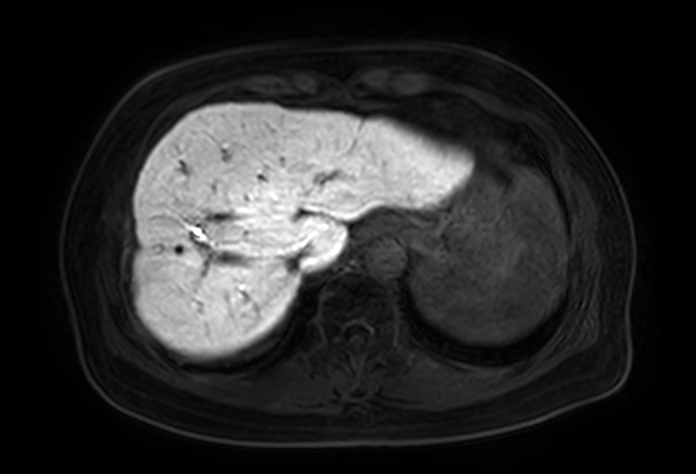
Preoperative liver MRI, hepatobiliary phase (gadoxetate), axial slice.
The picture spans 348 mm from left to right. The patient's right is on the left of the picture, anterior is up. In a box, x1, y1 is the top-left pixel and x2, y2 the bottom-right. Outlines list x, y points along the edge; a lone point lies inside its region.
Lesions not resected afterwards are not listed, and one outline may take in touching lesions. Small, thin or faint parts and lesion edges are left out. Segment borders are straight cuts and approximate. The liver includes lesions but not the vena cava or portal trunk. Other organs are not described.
{"liver": "outline 226,104 385,120 465,154 471,169 435,203 376,205 344,221 345,245 321,269 304,271 300,256 306,248 298,247 285,258 297,278 295,291 267,331 227,353 186,353 164,343 136,307 142,238 134,196 164,138 190,114", "spleen": "outline 534,198 539,198 557,232 557,279 531,321 503,335 474,335 446,323 443,315 434,315 422,301 420,286 451,290 469,284 516,235 518,214 524,202"}
No resected lesion lies on this slice.